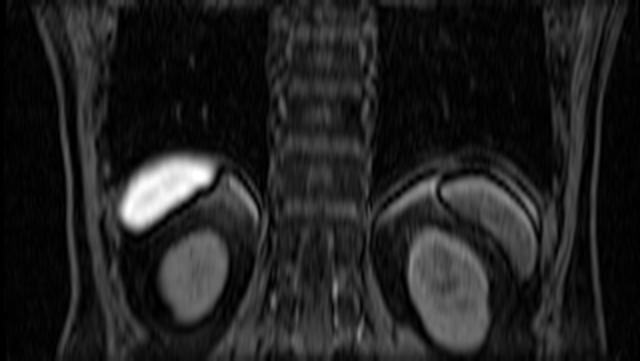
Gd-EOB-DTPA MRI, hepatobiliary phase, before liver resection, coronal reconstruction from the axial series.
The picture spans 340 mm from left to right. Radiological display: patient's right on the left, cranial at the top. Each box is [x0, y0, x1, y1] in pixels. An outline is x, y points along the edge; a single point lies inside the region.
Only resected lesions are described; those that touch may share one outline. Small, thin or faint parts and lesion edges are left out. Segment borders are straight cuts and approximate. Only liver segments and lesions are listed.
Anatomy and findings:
- Segment VI (right posterior section, inferior): (162, 186)
No resected lesion lies on this slice.